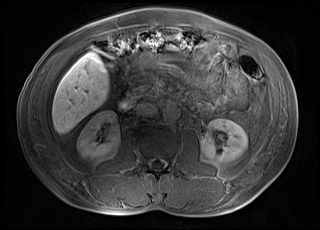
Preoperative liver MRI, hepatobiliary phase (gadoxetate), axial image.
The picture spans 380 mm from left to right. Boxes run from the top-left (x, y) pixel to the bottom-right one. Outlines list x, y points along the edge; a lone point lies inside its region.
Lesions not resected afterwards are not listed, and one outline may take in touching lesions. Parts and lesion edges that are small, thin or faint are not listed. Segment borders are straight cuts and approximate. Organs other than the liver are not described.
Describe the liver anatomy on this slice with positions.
Couinaud segment V: outline 88,54 94,54 101,62 106,72 108,86 104,99 75,97 57,93 56,91 62,79 81,58. Couinaud segment VI lies at outline 56,93 75,98 93,99 102,101 69,130 59,132 55,128 52,115 53,102.
No lesion that was later resected is cut by this slice.